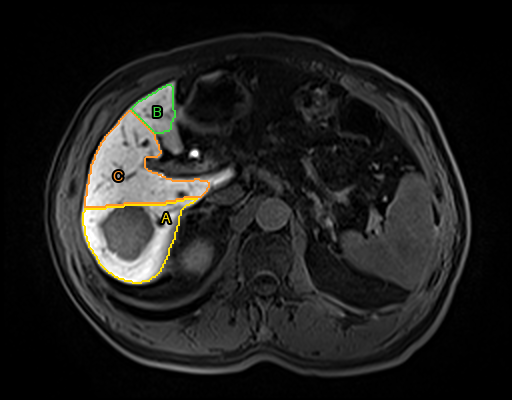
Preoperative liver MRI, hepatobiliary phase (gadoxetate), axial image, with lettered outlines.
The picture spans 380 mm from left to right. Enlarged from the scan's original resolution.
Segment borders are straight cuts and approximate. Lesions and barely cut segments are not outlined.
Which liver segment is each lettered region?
A: segment VI
B: segment IV
C: segment V